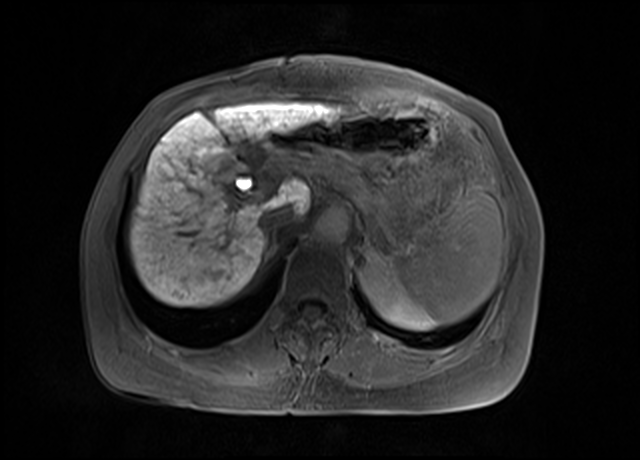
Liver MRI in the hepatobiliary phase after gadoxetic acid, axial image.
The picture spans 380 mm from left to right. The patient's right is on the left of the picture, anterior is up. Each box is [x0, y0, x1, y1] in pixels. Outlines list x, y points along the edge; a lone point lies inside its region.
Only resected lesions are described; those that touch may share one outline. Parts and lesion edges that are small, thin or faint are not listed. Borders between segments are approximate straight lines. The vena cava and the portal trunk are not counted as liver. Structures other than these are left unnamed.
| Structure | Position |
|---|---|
| liver | outline 250,104 315,104 333,110 333,115 283,131 270,129 263,135 219,126 223,153 217,167 197,167 211,180 228,214 246,206 259,210 261,255 251,277 221,299 211,303 164,301 146,287 132,253 134,216 150,156 180,120 199,114 217,126 218,110 and box [266, 180, 309, 213] |
| spleen | [402, 194, 501, 319] |
| focal liver lesion | [204, 268, 225, 281]; in segment VI; measuring 13 mm on this slice; darker than the surrounding parenchyma |